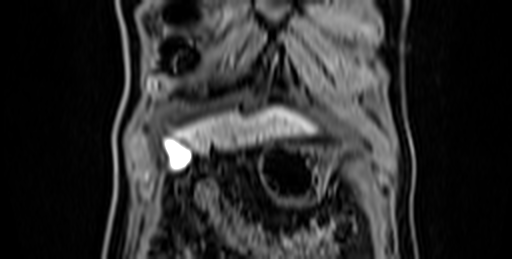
Gadoxetic acid (Gd-EOB-DTPA) enhanced liver MRI, hepatobiliary phase, coronal reformatted image.
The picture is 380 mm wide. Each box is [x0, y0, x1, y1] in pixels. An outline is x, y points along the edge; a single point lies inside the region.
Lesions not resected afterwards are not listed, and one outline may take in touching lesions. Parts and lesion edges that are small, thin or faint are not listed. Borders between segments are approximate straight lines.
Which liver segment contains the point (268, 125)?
Couinaud segment III.
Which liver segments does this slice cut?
Couinaud segments III and IV.
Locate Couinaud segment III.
Outline 259,109 296,109 300,117 311,118 317,132 298,133 298,141 264,141 262,145 244,145 242,149 216,148 212,138 218,136 216,122 219,117 227,117 229,113 247,117.
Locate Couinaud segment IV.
Outline 197,121 215,122 217,136 209,138 208,153 193,153 192,150 196,148 195,145 164,144 164,138 168,138 170,134 188,134 190,130 184,128 184,126 195,125.